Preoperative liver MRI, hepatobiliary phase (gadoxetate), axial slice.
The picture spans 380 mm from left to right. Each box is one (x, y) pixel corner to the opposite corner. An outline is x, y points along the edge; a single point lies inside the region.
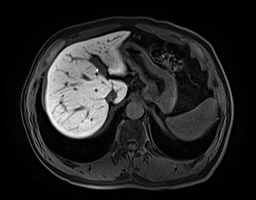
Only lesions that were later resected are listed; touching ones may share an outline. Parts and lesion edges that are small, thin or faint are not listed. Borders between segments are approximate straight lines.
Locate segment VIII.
Outline 55,59 58,59 67,63 87,78 102,86 104,86 108,92 107,94 103,99 92,102 58,106 47,109 45,97 48,72.
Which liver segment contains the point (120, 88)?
Segment I.
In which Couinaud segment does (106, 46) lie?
Segment III.
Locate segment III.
Outline 118,31 129,31 129,33 120,42 116,48 124,66 124,70 122,73 110,73 108,66 96,52 90,41 90,39.
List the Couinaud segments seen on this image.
Segments I, III, IV, VII and VIII.
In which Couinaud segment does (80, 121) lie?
Segment VII.